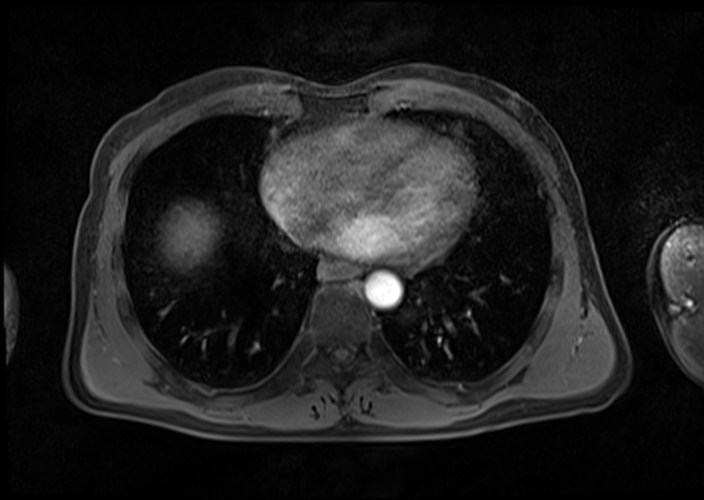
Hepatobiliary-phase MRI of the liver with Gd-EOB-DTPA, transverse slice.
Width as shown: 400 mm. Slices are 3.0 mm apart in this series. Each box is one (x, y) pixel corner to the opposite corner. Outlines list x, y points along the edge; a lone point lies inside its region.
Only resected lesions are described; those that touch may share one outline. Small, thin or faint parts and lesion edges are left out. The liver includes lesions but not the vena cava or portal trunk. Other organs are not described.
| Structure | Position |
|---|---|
| liver | (160, 206) to (217, 257) |
No lesion that was later resected is cut by this slice.